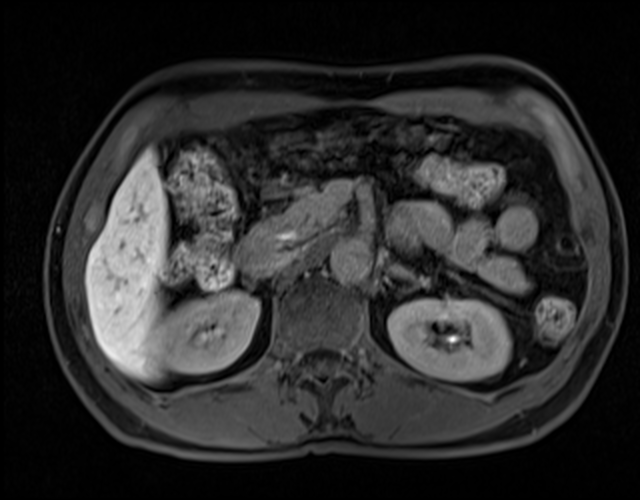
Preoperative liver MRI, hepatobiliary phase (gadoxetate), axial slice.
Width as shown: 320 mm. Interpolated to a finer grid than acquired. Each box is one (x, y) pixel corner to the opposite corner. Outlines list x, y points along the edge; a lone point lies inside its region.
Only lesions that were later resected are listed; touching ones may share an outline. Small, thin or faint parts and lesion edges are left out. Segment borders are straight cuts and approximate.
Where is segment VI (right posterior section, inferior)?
Outline 86,280 157,280 159,313 153,345 155,365 163,374 161,381 150,383 130,377 102,351 92,327.
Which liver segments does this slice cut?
Segments V and VI.
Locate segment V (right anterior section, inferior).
Outline 148,146 155,152 159,175 169,194 169,231 159,275 157,279 86,279 86,264 94,242 108,225 110,200 126,172.
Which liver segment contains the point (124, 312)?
Segment VI (right posterior section, inferior).